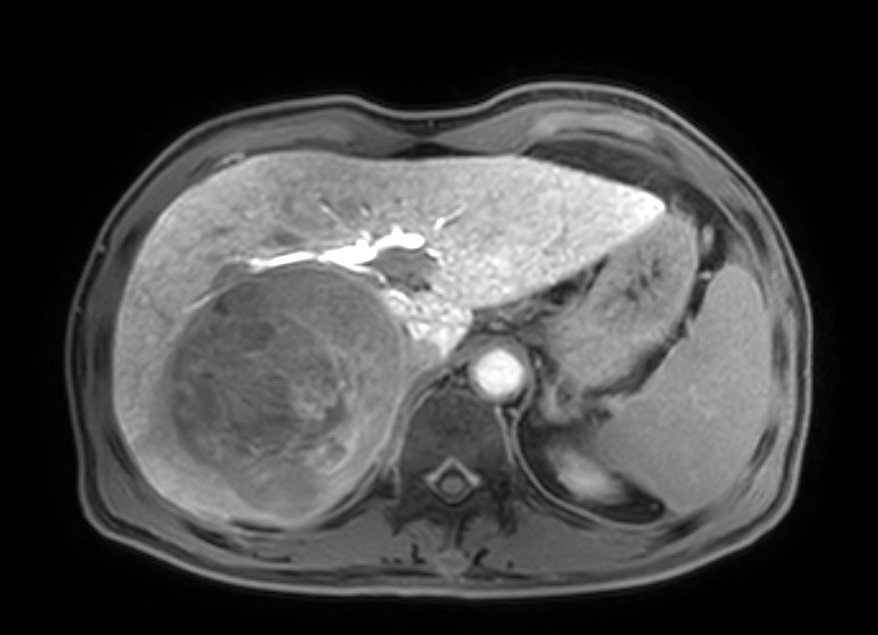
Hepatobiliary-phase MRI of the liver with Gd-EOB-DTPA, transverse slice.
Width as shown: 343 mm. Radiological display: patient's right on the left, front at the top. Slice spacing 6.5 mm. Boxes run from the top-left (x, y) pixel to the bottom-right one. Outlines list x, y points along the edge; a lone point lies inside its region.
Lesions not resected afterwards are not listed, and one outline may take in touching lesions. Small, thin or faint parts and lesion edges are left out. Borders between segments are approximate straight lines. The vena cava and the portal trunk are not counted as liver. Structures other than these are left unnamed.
The liver is seen at outline 259,152 334,152 375,161 510,156 645,192 662,204 641,226 601,248 575,270 510,297 470,307 466,331 429,370 414,364 409,332 399,322 406,343 403,412 369,477 312,522 281,529 239,521 231,525 170,501 147,486 116,406 114,332 134,254 157,212 188,183. The spleen is seen at outline 728,264 750,272 762,299 762,321 769,334 769,390 754,441 735,472 701,503 678,508 612,460 604,431 631,403 650,395 662,365 693,333 712,276. Focal liver lesion 1 lies at outline 288,264 319,265 369,290 396,321 405,360 387,443 323,516 299,526 254,513 220,479 194,467 170,429 165,408 169,361 196,313 229,281 and outline 423,340 433,341 440,348 442,354 442,361 436,363 434,367 429,370 425,370 415,365 412,360 412,350 414,346, lying in segment VII, extending into segment VIII, longest diameter 103 mm here (largest piece). Focal liver lesion 2 is seen at outline 349,196 354,197 359,203 358,211 351,215 343,213 340,208 342,200, located in segment IV, longest diameter 8 mm here.